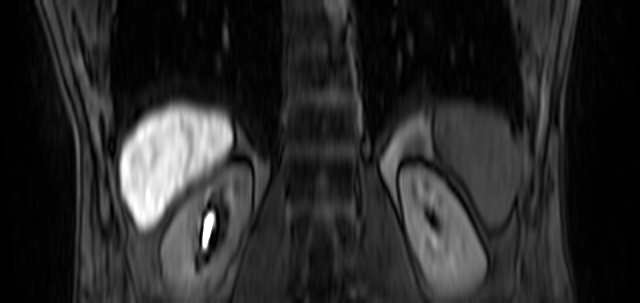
Hepatobiliary-phase MRI of the liver with Gd-EOB-DTPA, coronal reconstruction from the axial series.
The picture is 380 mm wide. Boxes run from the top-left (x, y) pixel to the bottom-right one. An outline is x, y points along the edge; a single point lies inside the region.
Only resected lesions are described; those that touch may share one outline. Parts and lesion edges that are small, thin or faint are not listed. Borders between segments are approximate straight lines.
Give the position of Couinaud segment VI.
Outline 143,121 226,121 231,132 231,145 221,160 214,161 206,171 201,171 175,191 165,203 161,215 144,231 130,210 120,180 122,152.
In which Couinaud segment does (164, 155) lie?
Couinaud segment VI.
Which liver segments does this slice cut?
Couinaud segments VI and VII.